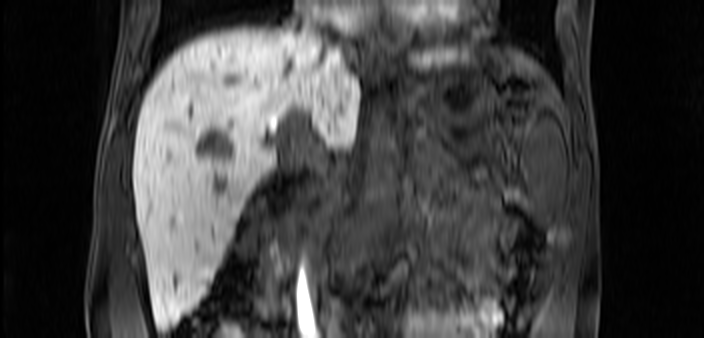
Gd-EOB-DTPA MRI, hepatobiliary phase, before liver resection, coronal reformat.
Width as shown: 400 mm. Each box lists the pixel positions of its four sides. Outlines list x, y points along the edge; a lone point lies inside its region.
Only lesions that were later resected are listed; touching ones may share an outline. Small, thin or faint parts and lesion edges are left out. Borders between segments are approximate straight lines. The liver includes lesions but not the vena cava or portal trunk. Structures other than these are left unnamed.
Liver: outline (233, 21) (296, 26) (342, 53) (359, 85) (355, 141) (348, 152) (331, 147) (302, 105) (291, 105) (281, 120) (273, 120) (265, 128) (265, 141) (275, 143) (275, 162) (237, 217) (207, 294) (168, 332) (157, 332) (134, 204) (138, 112) (150, 80) (174, 48) (207, 26) (231, 26). Spleen: left=528, top=121, right=565, bottom=216. The hepatic lesion lies at left=206, top=132, right=233, bottom=157, lying in segment V, 20 mm across on this slice, hypointense to the surrounding liver.